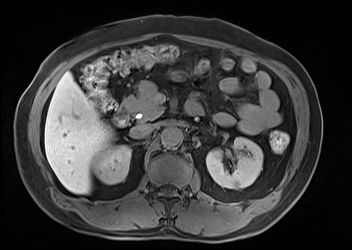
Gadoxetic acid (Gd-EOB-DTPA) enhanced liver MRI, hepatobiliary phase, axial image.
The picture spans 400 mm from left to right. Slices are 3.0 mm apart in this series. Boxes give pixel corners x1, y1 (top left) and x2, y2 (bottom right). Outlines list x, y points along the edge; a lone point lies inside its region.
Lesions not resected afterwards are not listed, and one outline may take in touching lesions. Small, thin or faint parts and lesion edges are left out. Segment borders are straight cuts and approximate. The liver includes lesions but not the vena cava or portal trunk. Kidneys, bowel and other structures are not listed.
The liver is seen at outline 67,71 70,72 73,81 91,104 99,122 104,127 106,134 105,140 93,154 89,162 89,189 85,193 74,192 61,182 47,158 45,148 45,125 49,106 58,83. Right paraspinal muscle group: outline 136,199 147,201 151,207 156,203 163,206 164,213 159,219 157,225 153,227 139,226 137,228 120,228 102,225 91,217 91,212 96,208 122,205. Left paraspinal muscle group: outline 196,202 205,203 214,207 229,206 239,208 242,210 244,217 238,225 215,233 206,234 202,231 197,233 184,231 176,225 176,218 173,215 173,209 177,204 187,209.